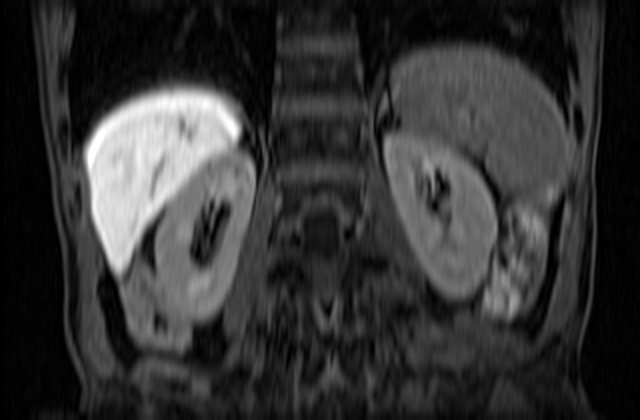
Liver MRI in the hepatobiliary phase after gadoxetic acid, coronal reformatted image.
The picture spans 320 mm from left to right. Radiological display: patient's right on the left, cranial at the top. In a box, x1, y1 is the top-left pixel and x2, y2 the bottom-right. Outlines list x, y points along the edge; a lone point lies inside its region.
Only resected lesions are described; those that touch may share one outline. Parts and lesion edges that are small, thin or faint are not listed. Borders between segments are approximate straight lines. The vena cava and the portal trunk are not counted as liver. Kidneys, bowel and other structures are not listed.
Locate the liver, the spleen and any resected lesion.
Liver: outline 149,91 214,91 225,105 241,113 239,145 203,160 171,201 161,204 161,215 153,218 148,230 139,232 141,243 133,246 133,257 121,278 115,279 92,222 90,176 82,155 90,134 109,112 128,105 131,98 146,98. The spleen occupies outline 435,42 498,49 537,78 559,113 563,152 559,173 534,195 503,195 482,148 464,145 490,140 486,125 404,131 404,113 394,103 398,64.